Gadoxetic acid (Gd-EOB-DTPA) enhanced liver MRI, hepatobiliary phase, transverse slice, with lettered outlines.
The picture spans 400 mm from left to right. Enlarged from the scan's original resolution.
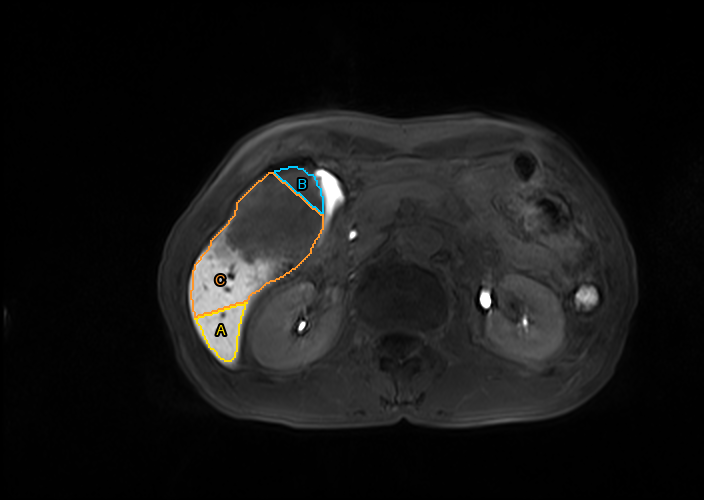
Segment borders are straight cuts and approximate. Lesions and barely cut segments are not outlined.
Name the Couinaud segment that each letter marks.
A: segment VI
B: segment IV
C: segment V